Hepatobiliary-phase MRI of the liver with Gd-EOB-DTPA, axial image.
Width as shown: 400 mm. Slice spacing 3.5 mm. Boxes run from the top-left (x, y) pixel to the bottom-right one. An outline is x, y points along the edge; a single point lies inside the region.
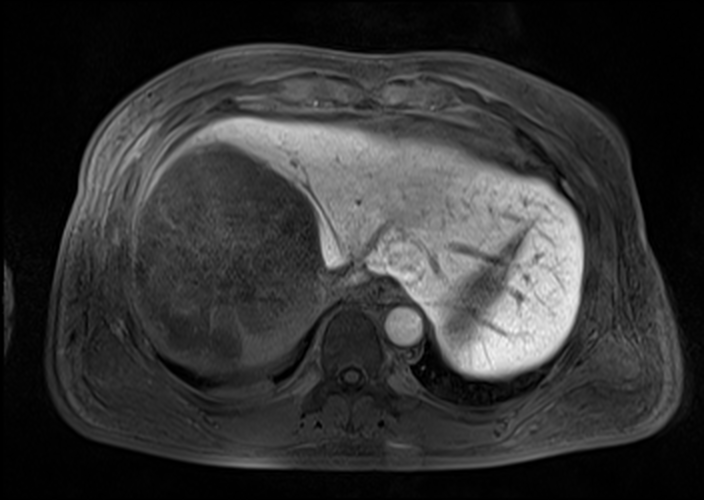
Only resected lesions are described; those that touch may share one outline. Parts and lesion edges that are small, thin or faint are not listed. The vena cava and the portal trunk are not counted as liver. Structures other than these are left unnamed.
Located structures:
- Liver: outline 228,118 353,130 396,146 447,150 545,184 575,210 581,226 585,271 571,333 525,371 462,373 442,357 436,324 402,282 352,257 329,278 317,319 283,355 221,371 192,369 164,355 132,301 134,210 154,170 184,138
- Hepatic lesion: outline 206,140 231,140 287,174 319,216 325,266 323,299 295,341 257,363 194,365 162,353 144,323 134,293 132,246 144,190 162,162; 130 mm across on this slice; darker than the surrounding parenchyma